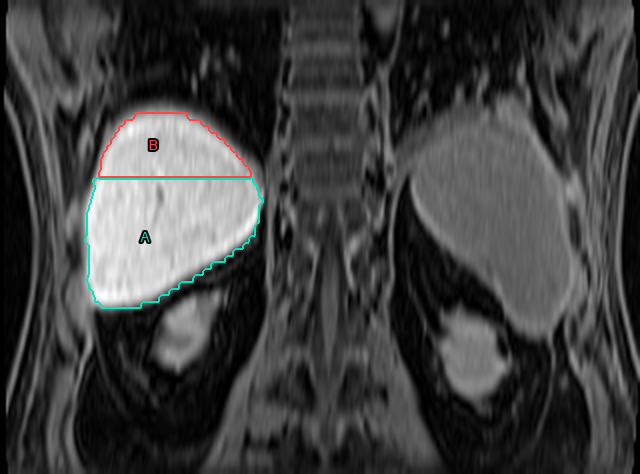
Gadoxetic acid (Gd-EOB-DTPA) enhanced liver MRI, hepatobiliary phase, coronal reformat, with lettered outlines.
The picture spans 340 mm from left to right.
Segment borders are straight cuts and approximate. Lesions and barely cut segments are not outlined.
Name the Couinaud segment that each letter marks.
A: Couinaud segment VI
B: Couinaud segment VII